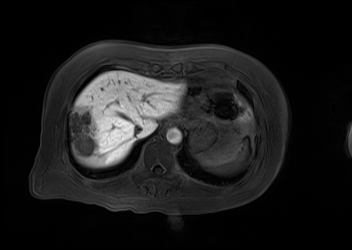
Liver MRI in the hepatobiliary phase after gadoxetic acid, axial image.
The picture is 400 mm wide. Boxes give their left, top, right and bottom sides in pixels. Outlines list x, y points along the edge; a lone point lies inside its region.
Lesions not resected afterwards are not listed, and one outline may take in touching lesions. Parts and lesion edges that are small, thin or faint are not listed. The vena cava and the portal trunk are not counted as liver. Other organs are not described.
The liver is seen at outline (109, 71) (127, 71) (155, 79) (164, 84) (182, 84) (182, 94) (178, 105) (171, 112) (158, 117) (141, 117) (142, 120) (155, 121) (156, 128) (145, 137) (139, 138) (137, 135) (143, 130) (143, 127) (137, 123) (133, 131) (135, 139) (121, 161) (107, 167) (88, 167) (80, 163) (73, 152) (70, 115) (82, 91) (102, 73). The spleen lies at outline (244, 146) (247, 147) (247, 152) (245, 153) (243, 160) (240, 161) (234, 168) (227, 170) (217, 169) (221, 166) (233, 163) (236, 157) (240, 154) (241, 151) (244, 148). The hepatic lesion is seen at outline (86, 111) (92, 115) (92, 120) (96, 124) (97, 131) (93, 138) (97, 142) (99, 147) (90, 156) (80, 156) (76, 153) (72, 142) (73, 132) (70, 117) (75, 112) (83, 113), measuring 54 mm on this slice, darker than the surrounding parenchyma.